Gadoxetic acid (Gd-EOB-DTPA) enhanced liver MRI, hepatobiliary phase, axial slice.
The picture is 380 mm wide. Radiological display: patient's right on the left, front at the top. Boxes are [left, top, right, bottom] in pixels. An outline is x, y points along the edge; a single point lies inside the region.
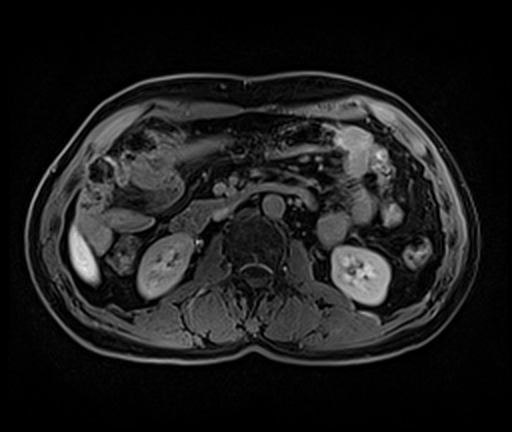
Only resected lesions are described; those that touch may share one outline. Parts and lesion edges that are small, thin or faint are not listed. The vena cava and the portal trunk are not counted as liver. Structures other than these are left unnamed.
{"liver": "outline 72,228 75,228 77,233 83,238 83,241 85,242 85,245 87,246 87,249 95,262 95,267 97,268 97,279 94,279 93,281 88,281 85,277 82,277 72,261 72,250 70,249 70,232 72,231", "right back muscle group (paraspinal)": "outline 214,290 233,296 238,308 243,300 237,337 210,339 209,331 198,333 188,325 183,311 181,327 195,338 189,343 138,331 138,316 144,312 177,308", "left back muscle group (paraspinal)": "outline 274,298 297,298 311,302 318,310 339,310 346,314 367,316 377,322 377,331 359,341 329,347 298,345 293,339 270,339 266,337 266,324 258,317 258,304 262,300"}
This slice passes through no resected lesion.